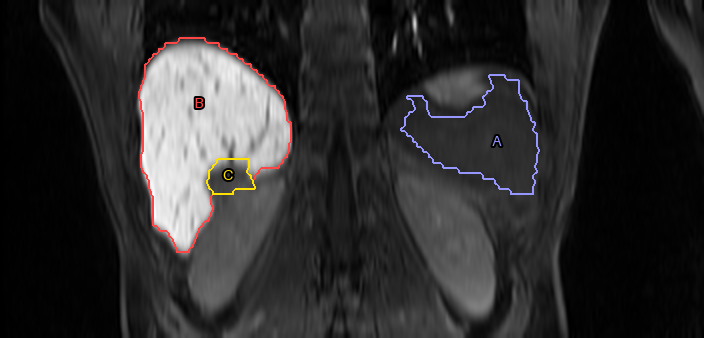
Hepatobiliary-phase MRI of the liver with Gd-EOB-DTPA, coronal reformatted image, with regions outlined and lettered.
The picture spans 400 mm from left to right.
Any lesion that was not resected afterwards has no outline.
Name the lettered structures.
A: spleen
B: liver
C: focal liver lesion (later resected)